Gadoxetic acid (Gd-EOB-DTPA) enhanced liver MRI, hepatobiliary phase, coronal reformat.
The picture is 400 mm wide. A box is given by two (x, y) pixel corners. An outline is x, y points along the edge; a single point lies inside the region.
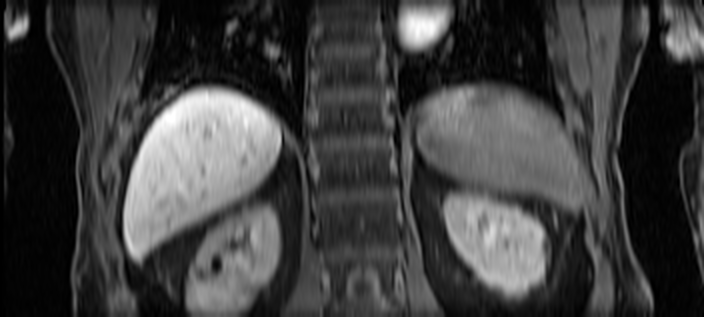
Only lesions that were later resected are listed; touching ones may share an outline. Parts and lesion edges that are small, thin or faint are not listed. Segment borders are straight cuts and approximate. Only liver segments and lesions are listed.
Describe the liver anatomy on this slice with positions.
S6 lies at (171, 185). S7 lies at (206, 116).
This slice passes through no resected lesion.